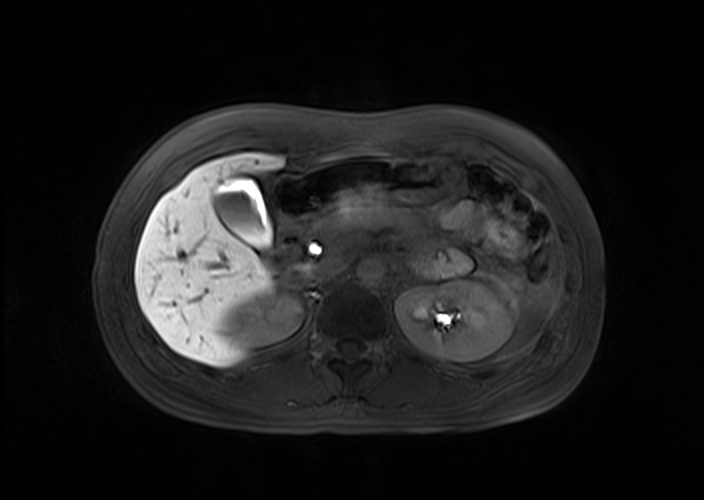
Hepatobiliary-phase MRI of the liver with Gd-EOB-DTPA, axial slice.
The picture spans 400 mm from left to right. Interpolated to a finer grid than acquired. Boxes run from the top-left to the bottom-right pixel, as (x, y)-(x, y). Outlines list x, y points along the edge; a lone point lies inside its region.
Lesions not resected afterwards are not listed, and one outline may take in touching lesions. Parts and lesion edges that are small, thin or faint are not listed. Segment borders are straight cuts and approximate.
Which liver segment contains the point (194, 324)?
Segment VI (right posterior section, inferior).
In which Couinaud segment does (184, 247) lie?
Segment V (right anterior section, inferior).
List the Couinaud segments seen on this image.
Segments IV, V and VI.